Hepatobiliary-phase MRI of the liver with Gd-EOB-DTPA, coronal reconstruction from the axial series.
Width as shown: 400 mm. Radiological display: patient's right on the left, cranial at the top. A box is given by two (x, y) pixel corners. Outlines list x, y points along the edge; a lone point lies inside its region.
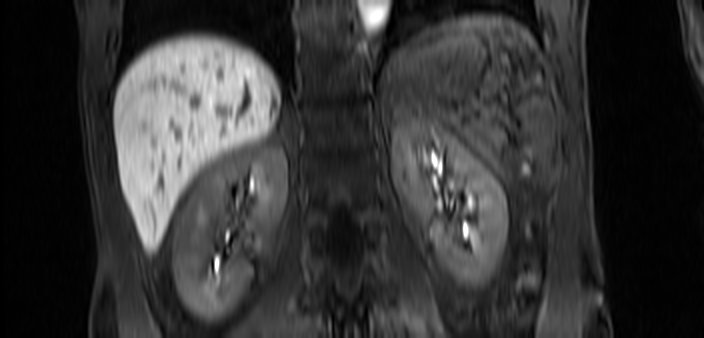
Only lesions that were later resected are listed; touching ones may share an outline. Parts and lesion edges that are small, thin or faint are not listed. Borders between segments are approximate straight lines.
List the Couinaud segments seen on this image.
Segments VI and VII.
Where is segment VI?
Outline (114, 111) (277, 111) (277, 114) (269, 130) (256, 142) (240, 142) (238, 147) (227, 147) (191, 175) (171, 207) (155, 252) (146, 252) (122, 188).
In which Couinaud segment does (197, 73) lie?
Segment VII.
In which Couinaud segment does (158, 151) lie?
Segment VI.